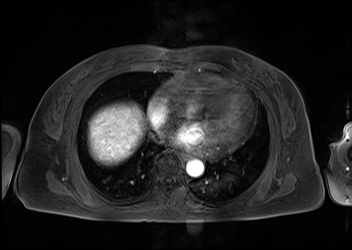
Liver MRI in the hepatobiliary phase after gadoxetic acid: 7 axial slices through the liver, ordered from head to feet.
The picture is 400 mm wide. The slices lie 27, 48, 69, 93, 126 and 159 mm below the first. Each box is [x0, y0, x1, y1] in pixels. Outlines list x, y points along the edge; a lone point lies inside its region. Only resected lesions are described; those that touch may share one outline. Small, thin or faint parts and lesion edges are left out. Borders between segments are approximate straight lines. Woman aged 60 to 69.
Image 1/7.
Cuts segments IV, VII and VIII.
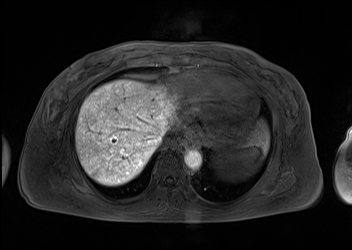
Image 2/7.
Cuts segments II, IV, VII and VIII.
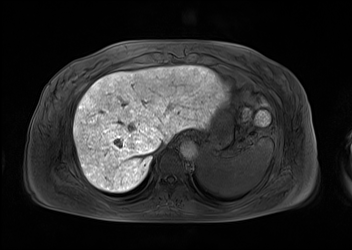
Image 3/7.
Cuts segments I, II, IV, VII and VIII.
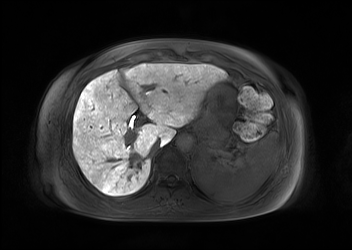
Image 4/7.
Cuts segments I, III, IV, VII and VIII.
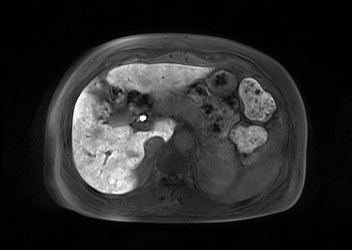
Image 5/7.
Cuts segments I, III, IV, V and VI. Liver lesion at [128, 148, 138, 157], in segment VI, 13 mm across on this slice, hypointense relative to the liver.
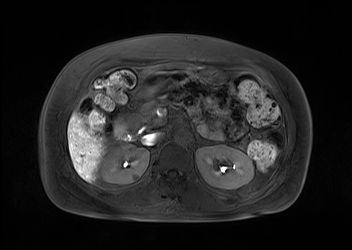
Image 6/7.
Cuts the liver.
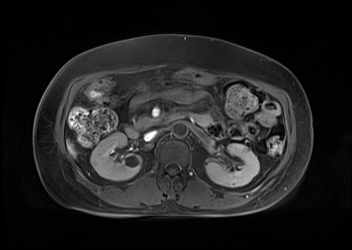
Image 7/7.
Cuts the liver.
Overall: liver lesion in segment VI, up to 14 mm across; later resected. Pathology after resection: hepatic metastasis.